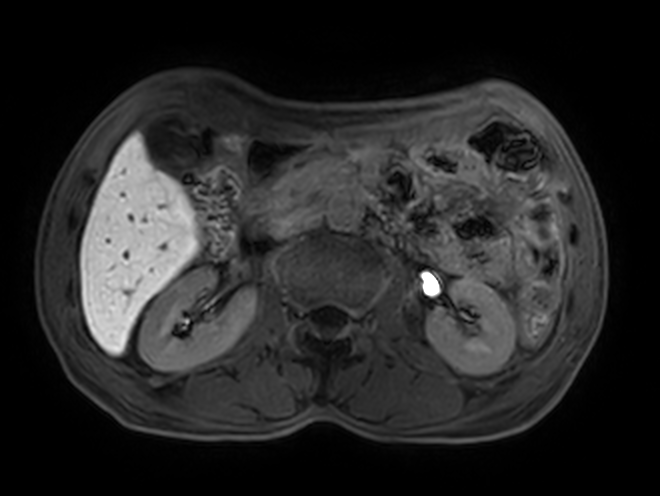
Preoperative liver MRI, hepatobiliary phase (gadoxetate), transverse slice.
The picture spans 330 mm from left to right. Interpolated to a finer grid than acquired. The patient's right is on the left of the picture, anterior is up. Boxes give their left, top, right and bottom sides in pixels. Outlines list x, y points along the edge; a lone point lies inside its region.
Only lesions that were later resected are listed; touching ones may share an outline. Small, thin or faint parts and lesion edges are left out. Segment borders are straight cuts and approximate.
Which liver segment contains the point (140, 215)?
Segment 5.
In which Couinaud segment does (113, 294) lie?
Segment 6.
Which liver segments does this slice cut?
Segments 5 and 6.